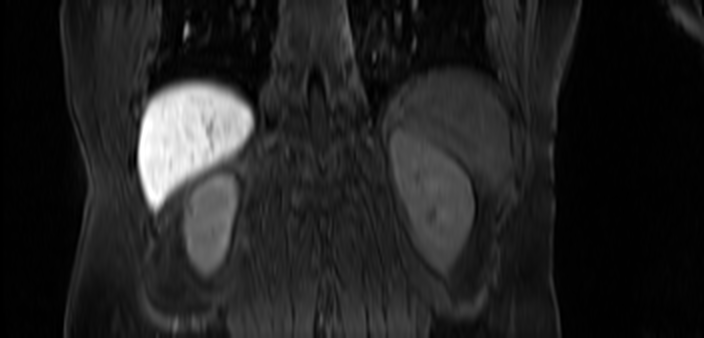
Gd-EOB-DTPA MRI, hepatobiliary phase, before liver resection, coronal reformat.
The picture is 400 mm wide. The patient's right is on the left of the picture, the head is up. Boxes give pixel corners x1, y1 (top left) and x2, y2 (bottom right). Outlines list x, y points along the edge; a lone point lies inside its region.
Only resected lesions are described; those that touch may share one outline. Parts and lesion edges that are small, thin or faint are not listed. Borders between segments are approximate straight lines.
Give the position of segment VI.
x1=138 y1=132 x2=249 y2=210.
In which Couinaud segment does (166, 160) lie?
Segment VI.
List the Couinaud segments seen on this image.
Segments VI and VII.
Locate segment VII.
x1=142 y1=79 x2=253 y2=131.